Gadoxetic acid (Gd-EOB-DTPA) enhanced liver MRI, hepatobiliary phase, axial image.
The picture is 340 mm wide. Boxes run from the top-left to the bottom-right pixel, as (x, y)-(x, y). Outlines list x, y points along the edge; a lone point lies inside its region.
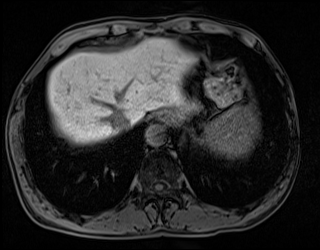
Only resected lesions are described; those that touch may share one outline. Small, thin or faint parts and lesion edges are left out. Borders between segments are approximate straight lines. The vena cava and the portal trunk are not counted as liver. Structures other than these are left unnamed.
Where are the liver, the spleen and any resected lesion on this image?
Liver: outline (151, 38) (173, 40) (196, 58) (195, 62) (180, 80) (183, 103) (162, 105) (147, 110) (141, 118) (132, 124) (125, 115) (125, 108) (112, 107) (110, 114) (103, 120) (112, 131) (108, 135) (88, 142) (77, 141) (66, 136) (54, 121) (48, 98) (48, 82) (53, 69) (75, 53) (112, 54) (130, 49). The spleen lies at outline (241, 110) (249, 110) (252, 112) (254, 120) (256, 121) (256, 134) (254, 135) (249, 150) (243, 152) (242, 154) (225, 154) (223, 151) (211, 147) (210, 139) (208, 138) (210, 137) (211, 129) (214, 125) (223, 120) (229, 120).